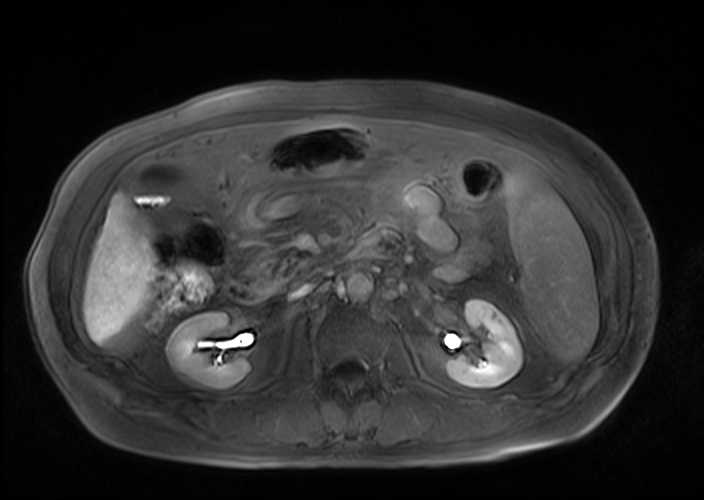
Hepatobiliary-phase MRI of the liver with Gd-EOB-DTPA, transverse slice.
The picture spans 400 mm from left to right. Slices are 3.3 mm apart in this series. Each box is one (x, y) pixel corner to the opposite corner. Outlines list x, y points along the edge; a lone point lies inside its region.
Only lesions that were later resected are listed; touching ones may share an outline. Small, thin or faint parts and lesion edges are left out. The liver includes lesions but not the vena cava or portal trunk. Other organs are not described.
The liver is seen at (84, 194) to (155, 343). The spleen occupies (510, 174) to (597, 355). The right paraspinal muscle group (erector spinae) lies at (291, 417). The left paraspinal muscle group (erector spinae) lies at (400, 417).
No resected lesion lies on this slice.